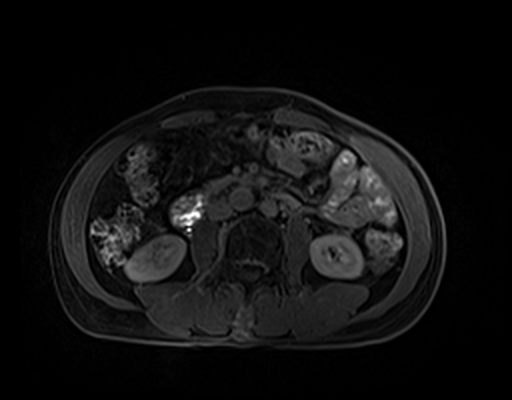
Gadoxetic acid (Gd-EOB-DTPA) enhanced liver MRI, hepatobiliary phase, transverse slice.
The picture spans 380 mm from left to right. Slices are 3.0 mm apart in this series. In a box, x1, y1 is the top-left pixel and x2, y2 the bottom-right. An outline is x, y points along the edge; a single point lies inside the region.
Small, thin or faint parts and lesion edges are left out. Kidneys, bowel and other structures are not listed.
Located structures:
- Right back muscle group (paraspinal): x1=148 y1=288 x2=239 y2=335
- Left back muscle group (paraspinal): x1=256 y1=290 x2=351 y2=337